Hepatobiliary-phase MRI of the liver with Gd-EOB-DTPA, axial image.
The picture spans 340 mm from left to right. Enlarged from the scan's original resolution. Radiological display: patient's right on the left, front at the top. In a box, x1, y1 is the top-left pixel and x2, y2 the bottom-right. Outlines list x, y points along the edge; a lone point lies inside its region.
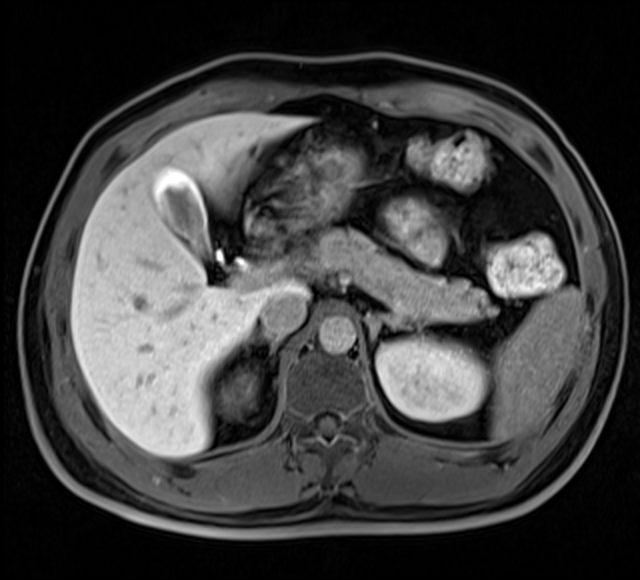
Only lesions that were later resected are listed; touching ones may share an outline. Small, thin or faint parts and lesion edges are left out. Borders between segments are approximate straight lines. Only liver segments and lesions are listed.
Anatomy and findings:
- Couinaud segment III: outline 248,112 271,114 272,116 301,116 309,121 277,137 260,139 250,143 240,124 234,119 234,114 247,114
- Couinaud segment IV: outline 226,114 233,114 251,145 223,187 208,189 191,173 171,163 162,165 151,179 132,167 168,134 192,122
- Couinaud segment V: outline 128,166 149,180 151,197 165,225 201,264 208,286 265,294 255,317 72,311 74,272 86,222 102,192
- Couinaud segment VI: outline 72,312 255,318 249,331 203,378 201,393 207,441 199,451 158,455 140,447 112,423 82,371 74,345
This slice passes through no resected lesion.